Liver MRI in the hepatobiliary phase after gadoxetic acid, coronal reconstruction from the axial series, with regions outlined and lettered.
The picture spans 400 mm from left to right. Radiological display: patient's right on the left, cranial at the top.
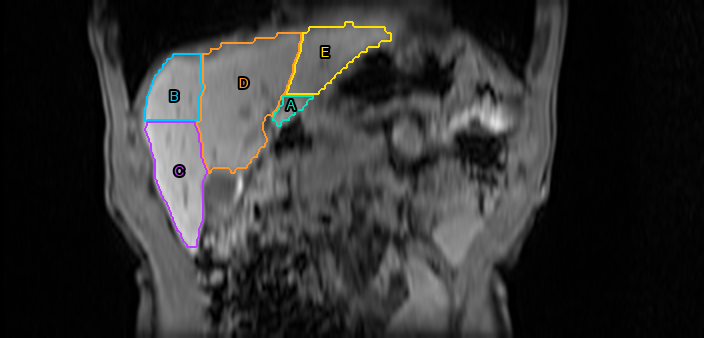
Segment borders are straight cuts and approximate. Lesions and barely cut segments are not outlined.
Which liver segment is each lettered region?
A: Couinaud segment III
B: Couinaud segment VIII
C: Couinaud segment V
D: Couinaud segment IV
E: Couinaud segment II